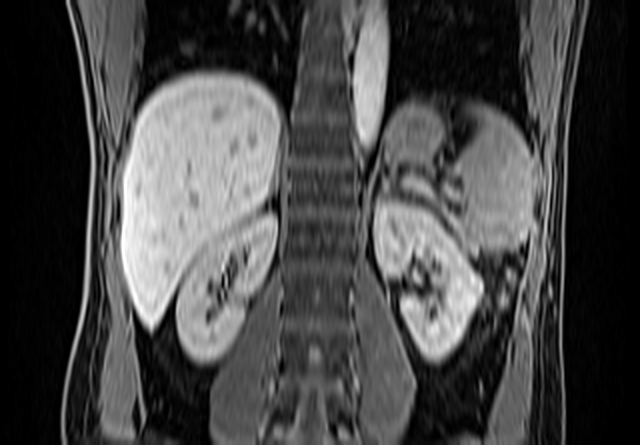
Hepatobiliary-phase MRI of the liver with Gd-EOB-DTPA, coronal reformat.
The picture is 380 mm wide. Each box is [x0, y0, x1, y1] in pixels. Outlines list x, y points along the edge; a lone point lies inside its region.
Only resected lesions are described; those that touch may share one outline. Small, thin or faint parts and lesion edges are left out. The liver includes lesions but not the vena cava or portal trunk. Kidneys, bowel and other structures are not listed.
The liver occupies [120, 71, 277, 328]. The spleen lies at [458, 106, 531, 252].